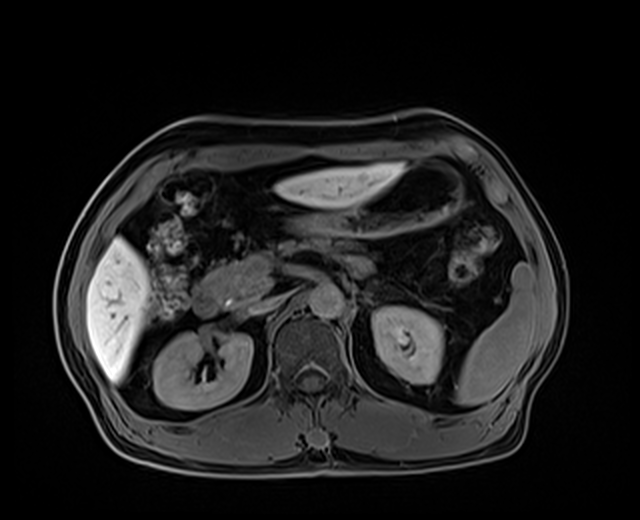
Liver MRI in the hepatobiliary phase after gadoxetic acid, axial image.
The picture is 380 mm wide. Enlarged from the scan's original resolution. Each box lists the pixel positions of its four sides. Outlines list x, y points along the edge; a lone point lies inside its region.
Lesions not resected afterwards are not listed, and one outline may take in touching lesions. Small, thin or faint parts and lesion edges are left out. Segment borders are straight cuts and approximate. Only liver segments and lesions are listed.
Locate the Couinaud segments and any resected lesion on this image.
Segment III: outline (402, 158) (407, 158) (411, 162) (411, 169) (405, 175) (389, 187) (362, 197) (351, 205) (304, 205) (280, 197) (272, 191) (272, 186) (276, 182) (306, 172) (342, 166) (371, 166) (386, 160). Segment V is seen at outline (120, 234) (133, 242) (153, 276) (155, 293) (149, 313) (88, 309) (88, 286) (94, 279) (94, 270) (104, 250). Segment VI: outline (88, 310) (139, 312) (151, 318) (135, 359) (119, 383) (106, 379) (92, 353) (86, 331).
This slice passes through no resected lesion.